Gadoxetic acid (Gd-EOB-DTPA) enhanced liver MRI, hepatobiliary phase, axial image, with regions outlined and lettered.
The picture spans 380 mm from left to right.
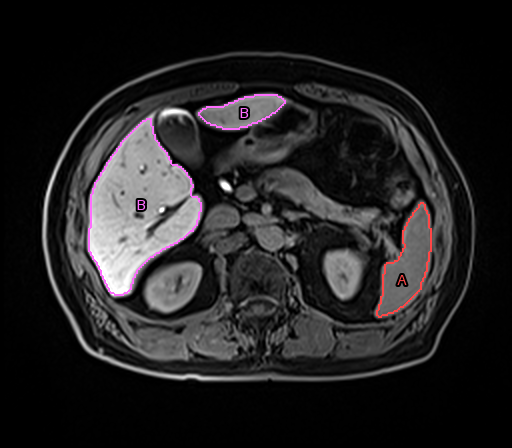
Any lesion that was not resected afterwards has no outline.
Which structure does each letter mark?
A: spleen
B: liver